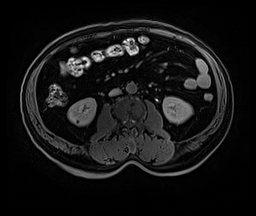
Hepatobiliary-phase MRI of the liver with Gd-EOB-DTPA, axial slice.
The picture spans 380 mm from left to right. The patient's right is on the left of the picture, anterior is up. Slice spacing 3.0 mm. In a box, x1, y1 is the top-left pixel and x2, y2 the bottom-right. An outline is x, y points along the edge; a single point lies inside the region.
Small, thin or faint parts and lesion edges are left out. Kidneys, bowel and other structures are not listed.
{"right paraspinal muscle group": "outline 115,136 118,141 120,137 124,136 127,142 127,146 122,150 125,153 122,159 119,160 109,157 107,160 109,162 101,163 90,155 89,150 93,144 109,141", "left paraspinal muscle group": "outline 145,133 151,140 155,137 157,140 168,140 173,144 174,152 166,162 157,163 155,157 148,161 144,161 140,158 139,153 141,149 136,146 136,138 140,135 144,140"}